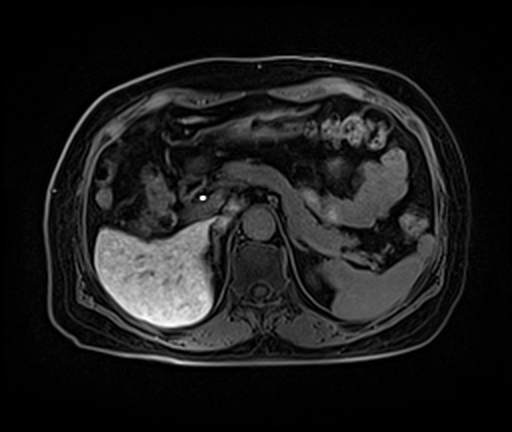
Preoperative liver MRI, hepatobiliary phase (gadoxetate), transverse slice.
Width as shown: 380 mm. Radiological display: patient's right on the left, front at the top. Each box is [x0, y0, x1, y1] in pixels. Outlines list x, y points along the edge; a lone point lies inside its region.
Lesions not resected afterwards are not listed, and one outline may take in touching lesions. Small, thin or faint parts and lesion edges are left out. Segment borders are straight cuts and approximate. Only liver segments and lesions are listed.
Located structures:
- Segment V (right anterior section, inferior): outline 198,222 207,222 207,241 203,249 100,279 94,252 98,234 102,230 115,230 149,244 167,240
- Segment VI (right posterior section, inferior): outline 200,250 203,250 203,267 209,274 211,305 201,319 187,325 156,325 128,313 100,281
No lesion that was later resected is cut by this slice.